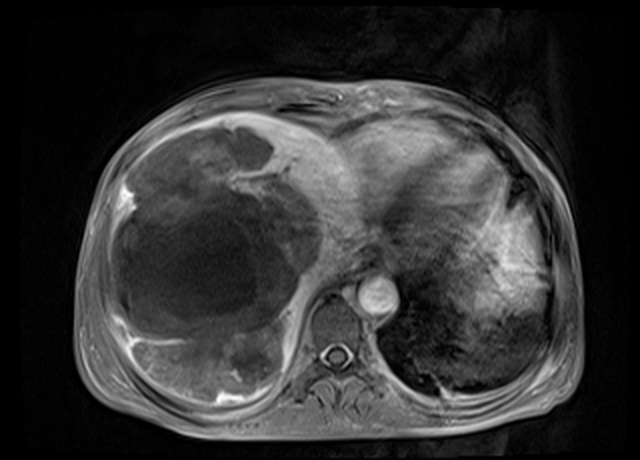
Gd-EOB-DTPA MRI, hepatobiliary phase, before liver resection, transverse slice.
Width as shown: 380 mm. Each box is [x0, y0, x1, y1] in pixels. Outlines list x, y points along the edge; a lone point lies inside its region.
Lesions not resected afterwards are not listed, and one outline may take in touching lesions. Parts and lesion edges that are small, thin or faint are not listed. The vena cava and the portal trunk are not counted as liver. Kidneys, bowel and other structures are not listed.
{"liver": "outline 222,114 261,114 270,120 317,132 349,172 351,189 359,202 359,223 349,237 337,242 331,267 315,282 299,308 291,349 279,383 247,403 210,407 166,399 130,369 126,356 110,335 104,315 102,254 110,198 114,195 116,180 128,162 152,142 200,120 and outline 524,196 531,202 533,219 541,230 541,253 547,278 545,303 533,311 480,311 472,299 474,288 498,259 506,224", "liver lesion": "outline 218,120 247,124 271,142 266,172 297,156 289,177 321,226 321,253 283,308 291,315 279,383 227,407 166,399 148,387 110,335 102,283 104,234 120,178 158,144; longest diameter 171 mm here; hypointense relative to the liver"}